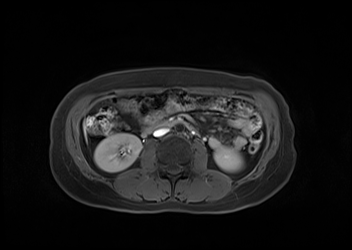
Preoperative liver MRI, hepatobiliary phase (gadoxetate), axial image.
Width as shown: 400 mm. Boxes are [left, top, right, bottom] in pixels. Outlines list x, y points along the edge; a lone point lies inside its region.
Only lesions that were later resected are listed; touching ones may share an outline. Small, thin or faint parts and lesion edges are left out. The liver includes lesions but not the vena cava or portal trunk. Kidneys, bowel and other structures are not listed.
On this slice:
- Right paraspinal musculature: outline 123,177 137,179 152,177 155,180 166,180 170,186 170,195 160,200 146,199 143,197 138,200 132,197 127,197 121,194 114,185 115,180
- Left paraspinal musculature: outline 195,177 206,181 226,182 229,184 229,188 220,198 213,200 202,199 197,201 186,201 184,198 181,199 174,194 175,186 178,181 192,181
This slice passes through no resected lesion.